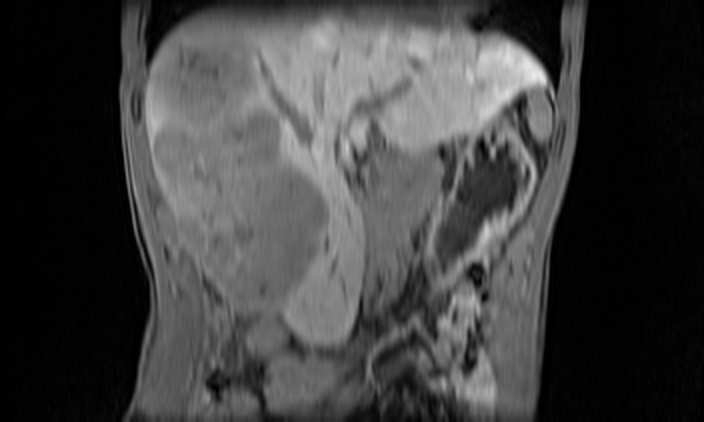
Preoperative liver MRI, hepatobiliary phase (gadoxetate), coronal reformatted image.
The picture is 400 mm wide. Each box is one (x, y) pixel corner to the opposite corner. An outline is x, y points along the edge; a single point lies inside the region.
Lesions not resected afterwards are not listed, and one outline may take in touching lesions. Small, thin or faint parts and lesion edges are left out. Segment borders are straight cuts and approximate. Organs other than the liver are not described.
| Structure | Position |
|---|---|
| segment II | outline 367,37 444,37 447,42 474,42 476,47 528,53 545,69 549,83 540,89 534,83 530,89 517,89 513,98 505,101 506,110 382,110 376,99 364,104 366,69 360,54 |
| segment III | outline 382,111 499,111 499,114 487,120 484,126 478,126 476,131 463,131 451,141 439,141 436,147 427,147 424,152 411,152 408,147 399,147 390,136 382,135 |
| segment IV | outline 310,11 344,16 387,33 365,38 359,54 365,98 335,133 333,156 345,188 363,212 365,228 359,309 342,347 309,347 298,325 310,204 304,154 318,119 318,91 306,67 and point (358, 130) |
| segment V | outline 240,127 295,127 305,149 309,204 303,233 298,337 292,325 294,315 284,315 282,310 273,315 229,310 214,289 230,251 228,228 238,220 240,209 244,156 |
| segment VI | outline 231,126 239,127 243,154 239,164 239,209 237,220 227,228 225,241 229,251 213,289 204,283 206,275 184,251 186,244 180,241 174,225 176,212 166,196 160,193 148,127 |
| segment VII | outline 222,11 235,11 237,17 233,51 227,54 231,83 225,85 223,96 233,106 231,125 147,126 148,106 144,101 148,80 154,72 156,54 166,38 197,16 220,16 |
| segment VIII | outline 241,5 298,5 301,11 309,11 305,67 309,83 314,84 317,91 317,119 313,126 232,125 234,106 224,96 226,85 232,83 228,54 234,51 238,35 236,11 |
| hepatic lesion | box (152, 16) to (333, 315); lying in segments V, VI and VII; longest diameter 174 mm here |